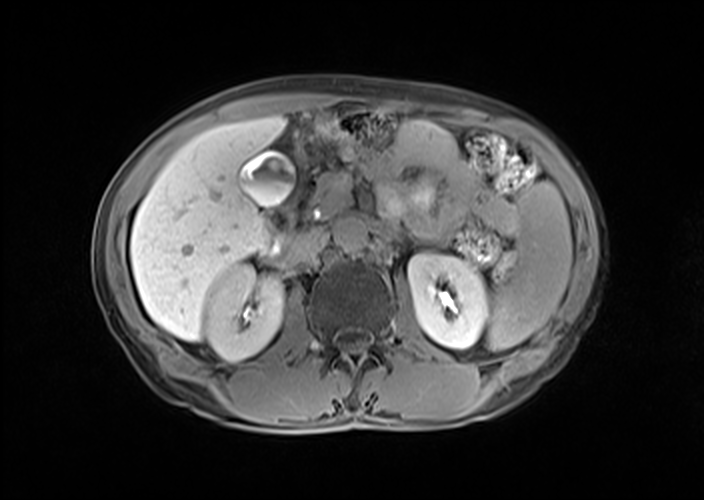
Gadoxetic acid (Gd-EOB-DTPA) enhanced liver MRI, hepatobiliary phase, axial slice.
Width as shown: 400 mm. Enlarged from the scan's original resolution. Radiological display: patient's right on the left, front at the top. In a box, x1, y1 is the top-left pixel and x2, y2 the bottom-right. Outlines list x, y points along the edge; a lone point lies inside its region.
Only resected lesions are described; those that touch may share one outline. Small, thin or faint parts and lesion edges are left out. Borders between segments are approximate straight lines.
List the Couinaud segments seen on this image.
Segments IV, V and VI.
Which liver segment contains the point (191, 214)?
Segment V (right anterior section, inferior).
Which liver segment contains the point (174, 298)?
Segment VI (right posterior section, inferior).